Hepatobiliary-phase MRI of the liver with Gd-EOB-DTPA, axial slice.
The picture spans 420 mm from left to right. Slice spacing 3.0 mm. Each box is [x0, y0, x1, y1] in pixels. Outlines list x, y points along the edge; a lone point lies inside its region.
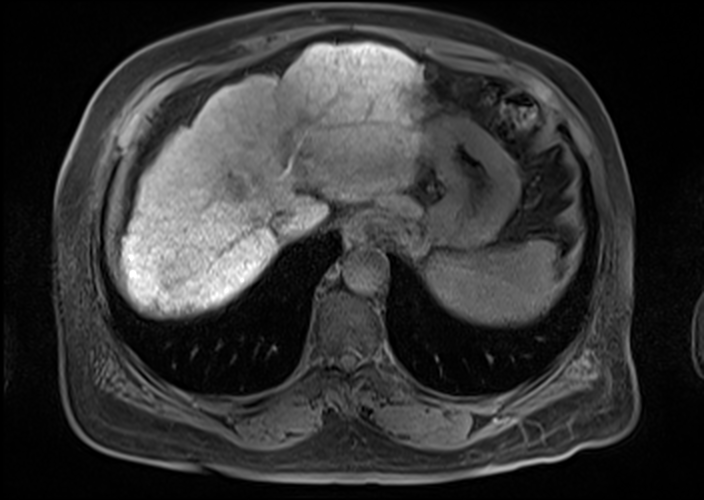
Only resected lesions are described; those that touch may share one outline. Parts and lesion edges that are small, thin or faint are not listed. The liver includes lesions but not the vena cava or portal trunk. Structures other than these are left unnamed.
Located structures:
- Liver: [122, 40, 423, 315]
- Spleen: [428, 242, 559, 321]
- Lesion: [158, 266, 187, 299]; 22 mm across on this slice